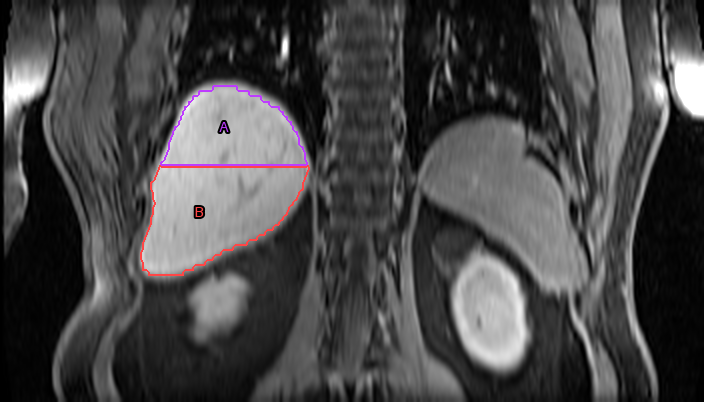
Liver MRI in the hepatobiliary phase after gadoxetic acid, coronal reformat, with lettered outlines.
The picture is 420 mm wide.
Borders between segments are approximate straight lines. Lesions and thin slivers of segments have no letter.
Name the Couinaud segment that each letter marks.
A: Couinaud segment VII
B: Couinaud segment VI